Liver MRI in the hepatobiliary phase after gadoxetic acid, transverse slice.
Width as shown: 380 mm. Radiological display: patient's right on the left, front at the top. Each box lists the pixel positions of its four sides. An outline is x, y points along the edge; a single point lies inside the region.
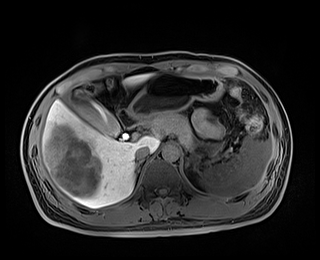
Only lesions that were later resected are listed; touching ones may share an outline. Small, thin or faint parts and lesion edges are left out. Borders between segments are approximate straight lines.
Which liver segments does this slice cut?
S1, S3, S5 and S6.
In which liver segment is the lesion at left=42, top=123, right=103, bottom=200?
S5 and S6.
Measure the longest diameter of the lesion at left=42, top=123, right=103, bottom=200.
About 98 mm.
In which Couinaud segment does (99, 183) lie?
S6.
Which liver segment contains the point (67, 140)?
S5.
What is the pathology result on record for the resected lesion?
Hepatocellular carcinoma.